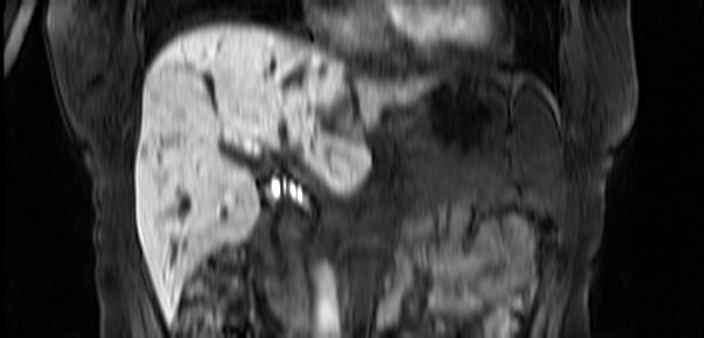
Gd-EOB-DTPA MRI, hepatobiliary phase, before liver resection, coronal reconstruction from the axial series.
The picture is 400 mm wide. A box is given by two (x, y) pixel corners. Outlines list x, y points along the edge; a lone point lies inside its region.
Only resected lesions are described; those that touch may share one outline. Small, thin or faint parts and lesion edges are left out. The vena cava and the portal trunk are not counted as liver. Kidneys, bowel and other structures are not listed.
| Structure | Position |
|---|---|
| liver | outline (215, 16) (276, 26) (291, 42) (324, 53) (327, 63) (342, 63) (347, 79) (435, 83) (430, 94) (381, 107) (383, 130) (365, 133) (369, 172) (353, 194) (334, 194) (298, 147) (233, 157) (255, 175) (259, 220) (244, 242) (223, 242) (197, 260) (166, 326) (136, 225) (144, 80) (169, 37) |
| spleen | (516, 90)-(559, 179) |
| lesion | (340, 111)-(381, 136); longest diameter 26 mm here |